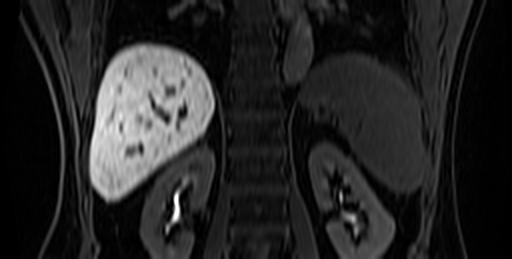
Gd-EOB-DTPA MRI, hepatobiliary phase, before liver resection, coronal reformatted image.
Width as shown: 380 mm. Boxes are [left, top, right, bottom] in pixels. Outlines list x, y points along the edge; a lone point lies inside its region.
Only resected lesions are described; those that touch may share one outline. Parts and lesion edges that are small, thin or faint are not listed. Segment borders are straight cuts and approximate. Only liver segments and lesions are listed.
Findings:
- S6: [90, 113, 211, 201]
- S7: [96, 45, 213, 113]
No resected lesion lies on this slice.